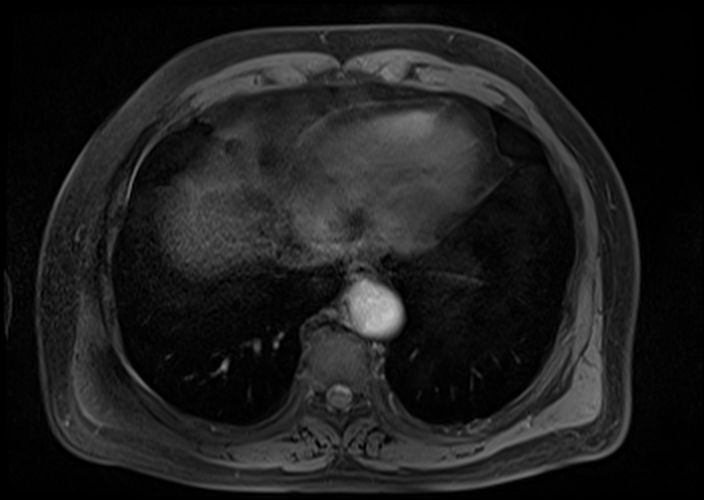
Liver MRI in the hepatobiliary phase after gadoxetic acid, axial image.
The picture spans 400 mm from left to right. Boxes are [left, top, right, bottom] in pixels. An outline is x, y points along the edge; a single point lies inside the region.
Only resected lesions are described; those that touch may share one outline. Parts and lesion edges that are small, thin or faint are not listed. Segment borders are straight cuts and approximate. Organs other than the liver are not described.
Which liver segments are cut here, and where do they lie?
Segment IV: outline 230,160 259,162 269,172 279,194 285,222 283,245 194,169 202,164. Segment VIII: outline 188,166 283,249 277,255 248,257 211,277 190,275 176,267 156,231 154,202 158,188 175,184.